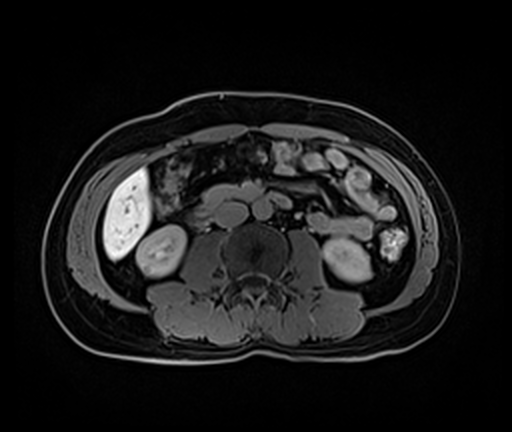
Gadoxetic acid (Gd-EOB-DTPA) enhanced liver MRI, hepatobiliary phase, transverse slice.
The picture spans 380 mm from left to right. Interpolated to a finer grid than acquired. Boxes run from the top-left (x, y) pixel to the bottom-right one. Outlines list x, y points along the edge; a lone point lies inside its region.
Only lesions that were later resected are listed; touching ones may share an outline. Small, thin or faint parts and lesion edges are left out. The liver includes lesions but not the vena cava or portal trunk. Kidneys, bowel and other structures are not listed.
Liver: (104, 170) to (149, 259). The right paraspinal musculature is seen at (154, 300) to (253, 345). The left paraspinal musculature is seen at (256, 300) to (365, 345).
No resected lesion lies on this slice.